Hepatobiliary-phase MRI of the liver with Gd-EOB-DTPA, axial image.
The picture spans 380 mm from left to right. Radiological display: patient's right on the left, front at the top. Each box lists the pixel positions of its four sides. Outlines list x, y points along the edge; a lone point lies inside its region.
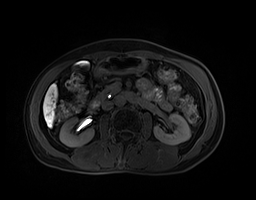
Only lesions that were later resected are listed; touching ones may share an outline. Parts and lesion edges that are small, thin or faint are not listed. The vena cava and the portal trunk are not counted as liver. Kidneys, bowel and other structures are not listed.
Liver: left=43, top=84, right=57, bottom=126. Right paraspinal muscle group: left=72, top=144, right=119, bottom=167. The left paraspinal muscle group occupies left=129, top=146, right=177, bottom=167.
No lesion that was later resected is cut by this slice.